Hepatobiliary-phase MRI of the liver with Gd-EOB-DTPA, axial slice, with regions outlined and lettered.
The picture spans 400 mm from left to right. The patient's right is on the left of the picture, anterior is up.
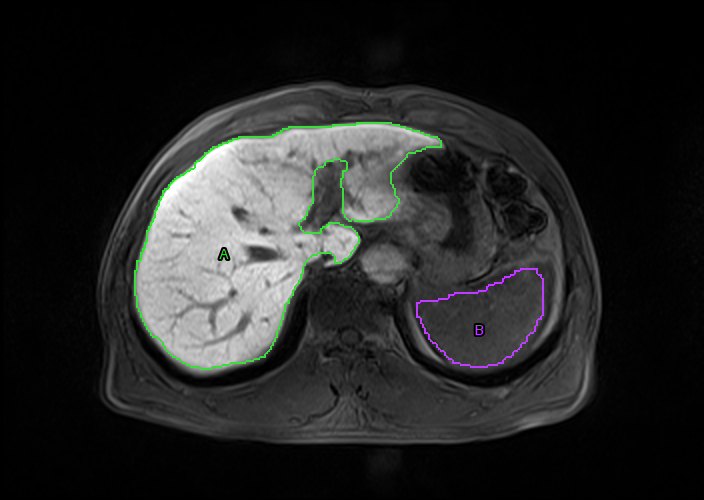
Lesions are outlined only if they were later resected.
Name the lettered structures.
A: liver
B: spleen